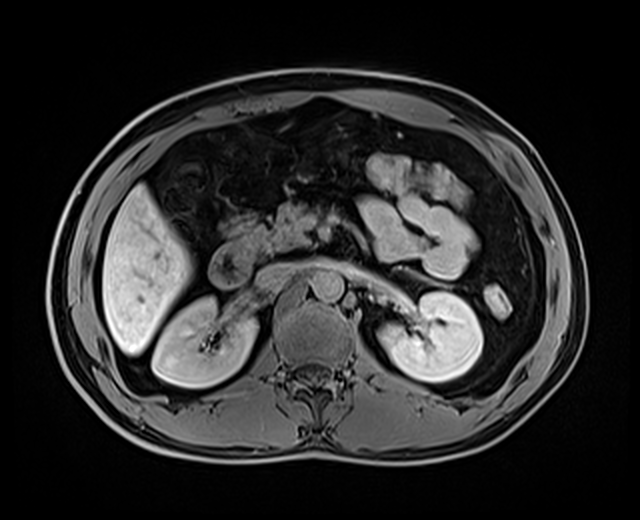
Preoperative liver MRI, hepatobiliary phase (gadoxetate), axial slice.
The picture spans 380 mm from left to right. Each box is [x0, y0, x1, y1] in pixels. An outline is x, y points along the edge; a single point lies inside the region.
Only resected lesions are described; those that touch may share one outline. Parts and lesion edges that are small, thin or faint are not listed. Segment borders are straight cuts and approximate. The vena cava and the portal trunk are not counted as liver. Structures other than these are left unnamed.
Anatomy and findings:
- Liver: outline 136,186 145,188 159,217 185,252 187,271 183,285 165,308 147,343 139,351 130,353 120,347 108,325 102,282 112,224 120,206
- Right paraspinal muscle group: outline 266,386 285,392 292,402 309,408 311,421 297,428 293,443 208,443 170,429 150,411 152,406 159,406 170,414 179,414 209,406 213,412 226,400
- Left paraspinal muscle group: outline 358,386 378,394 399,394 451,406 460,416 468,410 477,410 479,421 469,431 445,441 397,447 346,447 334,439 334,430 326,423 324,410 334,400 345,400
No lesion that was later resected is cut by this slice.